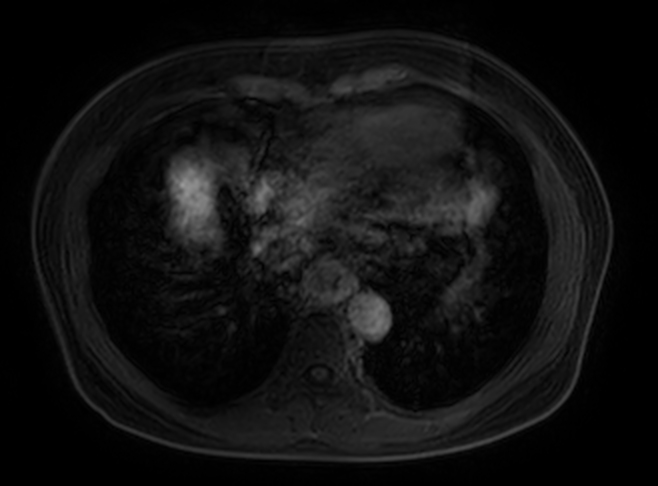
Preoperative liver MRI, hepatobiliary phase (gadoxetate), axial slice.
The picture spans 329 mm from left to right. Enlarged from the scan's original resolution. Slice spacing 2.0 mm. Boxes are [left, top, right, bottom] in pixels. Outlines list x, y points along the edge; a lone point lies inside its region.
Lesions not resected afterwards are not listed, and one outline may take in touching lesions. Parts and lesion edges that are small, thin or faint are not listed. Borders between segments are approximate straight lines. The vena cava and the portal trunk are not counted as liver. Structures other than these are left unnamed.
The liver occupies [168, 144, 251, 241] and [448, 182, 493, 227].
This slice passes through no resected lesion.